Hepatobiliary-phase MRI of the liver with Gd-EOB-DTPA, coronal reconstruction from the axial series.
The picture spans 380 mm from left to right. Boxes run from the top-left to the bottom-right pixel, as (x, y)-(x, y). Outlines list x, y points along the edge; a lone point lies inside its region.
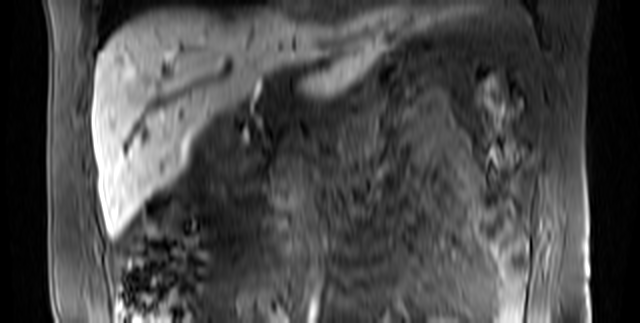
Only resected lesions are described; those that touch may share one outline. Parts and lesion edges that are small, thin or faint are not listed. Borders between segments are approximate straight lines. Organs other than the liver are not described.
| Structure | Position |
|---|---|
| Couinaud segment II | outline (381, 5) (430, 5) (461, 14) (454, 25) (426, 25) (401, 35) (370, 66) (288, 65) (288, 21) (336, 26) |
| Couinaud segment III | outline (316, 67) (365, 67) (365, 70) (335, 96) (310, 96) (302, 83) |
| Couinaud segment IV | outline (235, 15) (286, 15) (287, 65) (265, 76) (257, 90) (244, 102) (238, 102) (236, 107) (225, 107) (230, 21) |
| Couinaud segment V | outline (92, 113) (211, 113) (207, 121) (191, 134) (187, 144) (187, 162) (177, 178) (149, 194) (116, 235) (110, 234) (106, 224) (98, 188) |
| Couinaud segment VIII | outline (157, 5) (202, 5) (205, 10) (220, 10) (222, 15) (229, 16) (229, 60) (223, 106) (218, 112) (92, 112) (96, 62) (106, 42) (115, 31) (122, 29) (126, 21) (134, 21) (143, 10) (154, 10) |
This slice passes through no resected lesion.